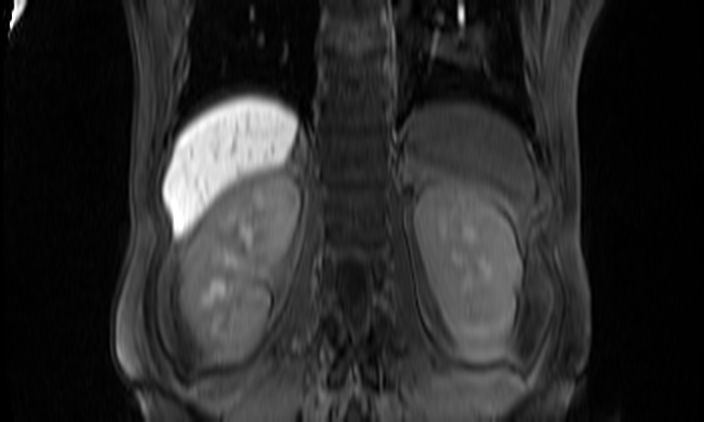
Liver MRI in the hepatobiliary phase after gadoxetic acid, coronal reformat.
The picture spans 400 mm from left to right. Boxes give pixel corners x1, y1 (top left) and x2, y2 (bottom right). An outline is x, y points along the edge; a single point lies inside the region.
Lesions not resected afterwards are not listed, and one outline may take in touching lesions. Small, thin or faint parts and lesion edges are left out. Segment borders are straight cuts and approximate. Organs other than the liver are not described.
Couinaud segment VI is seen at (186, 204). Couinaud segment VII lies at (250, 134).
No resected lesion lies on this slice.